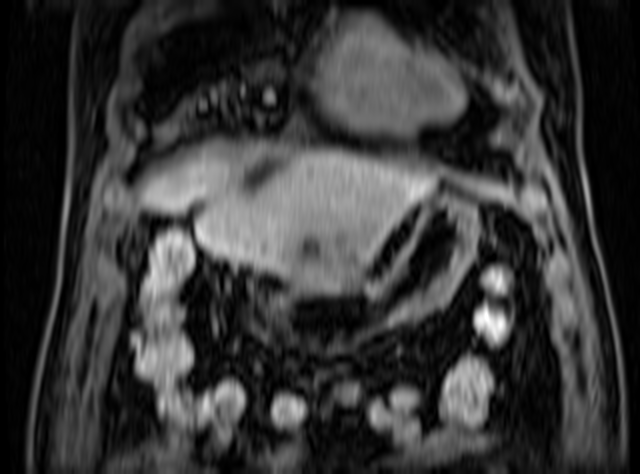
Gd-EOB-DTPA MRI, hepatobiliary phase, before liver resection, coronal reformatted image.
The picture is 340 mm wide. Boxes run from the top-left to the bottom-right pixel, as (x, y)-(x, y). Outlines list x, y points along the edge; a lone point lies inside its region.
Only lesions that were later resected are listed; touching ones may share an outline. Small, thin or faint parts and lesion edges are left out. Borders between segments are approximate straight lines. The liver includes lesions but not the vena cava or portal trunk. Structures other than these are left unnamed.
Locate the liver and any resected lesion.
The liver lies at (144, 151)-(435, 282). The hepatic lesion lies at (238, 158)-(293, 196), located in segment III with extension into segment II, longest diameter 35 mm here, darker than the surrounding parenchyma.